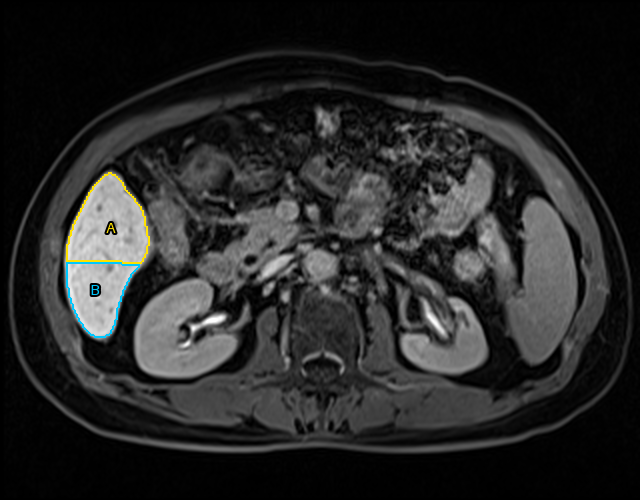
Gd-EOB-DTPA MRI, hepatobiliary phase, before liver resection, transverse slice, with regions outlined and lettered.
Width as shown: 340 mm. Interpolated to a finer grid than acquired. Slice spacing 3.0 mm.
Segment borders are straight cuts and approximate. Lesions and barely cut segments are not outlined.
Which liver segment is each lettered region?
A: S5
B: S6